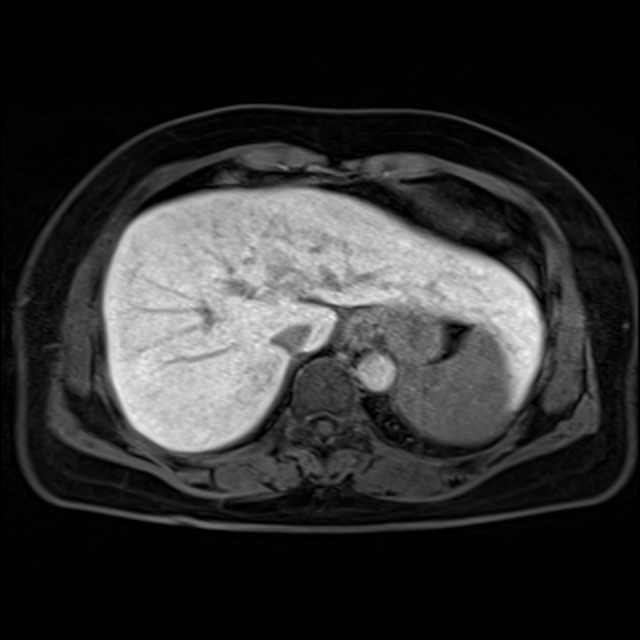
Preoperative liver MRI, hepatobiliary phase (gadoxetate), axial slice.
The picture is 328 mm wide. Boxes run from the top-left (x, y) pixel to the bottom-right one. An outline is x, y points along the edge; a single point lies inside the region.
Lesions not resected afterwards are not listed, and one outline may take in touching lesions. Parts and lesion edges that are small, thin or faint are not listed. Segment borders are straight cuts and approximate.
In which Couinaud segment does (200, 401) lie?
Segment VII.
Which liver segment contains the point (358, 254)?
Segment II.
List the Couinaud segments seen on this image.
Segments I, II, IV, VII and VIII.
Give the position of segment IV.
Outline 284,184 297,186 299,190 311,282 311,297 287,305 130,227 144,210 184,192 275,188.
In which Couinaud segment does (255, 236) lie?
Segment IV.